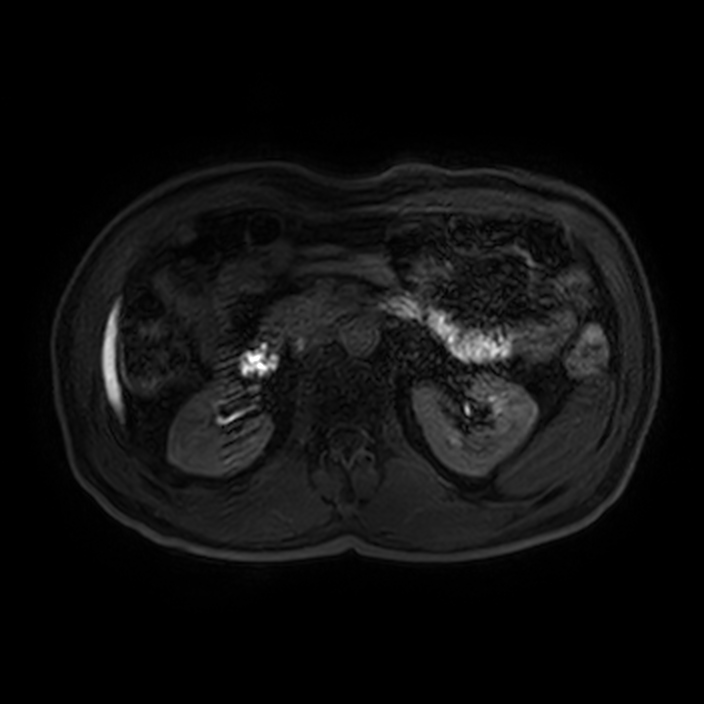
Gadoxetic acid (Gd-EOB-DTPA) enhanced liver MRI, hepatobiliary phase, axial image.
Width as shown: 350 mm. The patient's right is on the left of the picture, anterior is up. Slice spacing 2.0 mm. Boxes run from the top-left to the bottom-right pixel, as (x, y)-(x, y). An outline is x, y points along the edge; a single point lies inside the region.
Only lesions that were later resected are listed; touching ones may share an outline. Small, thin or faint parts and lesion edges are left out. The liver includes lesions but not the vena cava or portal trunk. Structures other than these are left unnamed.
Liver: outline (112, 318) (113, 327) (115, 328) (115, 335) (113, 336) (113, 373) (115, 374) (115, 383) (117, 384) (117, 393) (119, 394) (119, 401) (117, 403) (112, 401) (108, 393) (106, 372) (104, 371) (104, 344) (106, 343) (108, 324). The spleen occupies outline (578, 398) (589, 398) (599, 410) (599, 433) (591, 440) (589, 449) (543, 489) (529, 495) (508, 493) (500, 485) (500, 476) (519, 462) (532, 442) (544, 430) (553, 428) (566, 415) (568, 406) (578, 403). The right back muscle group (paraspinal) occupies outline (304, 460) (309, 462) (310, 474) (327, 472) (339, 482) (337, 495) (325, 496) (333, 506) (327, 523) (285, 537) (262, 539) (224, 533) (198, 519) (196, 510) (200, 506) (251, 498). The left back muscle group (paraspinal) is seen at outline (394, 462) (403, 462) (423, 474) (448, 500) (507, 512) (507, 521) (463, 541) (408, 543) (380, 535) (364, 521) (364, 506) (372, 500) (358, 491) (358, 476) (368, 470) (385, 474).
This slice passes through no resected lesion.